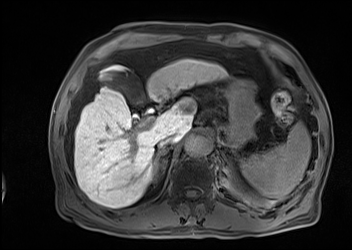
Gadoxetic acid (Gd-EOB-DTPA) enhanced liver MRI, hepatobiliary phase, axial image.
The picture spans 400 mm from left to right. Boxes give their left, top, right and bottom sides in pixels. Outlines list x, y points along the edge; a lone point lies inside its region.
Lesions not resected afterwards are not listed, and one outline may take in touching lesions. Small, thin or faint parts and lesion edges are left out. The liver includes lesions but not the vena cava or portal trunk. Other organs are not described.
{"liver": "outline (103, 88) (119, 93) (130, 113) (130, 126) (145, 130) (152, 130) (157, 117) (170, 110) (183, 97) (191, 97) (197, 102) (191, 127) (177, 142) (172, 143) (171, 137) (174, 135) (170, 134) (153, 145) (151, 176) (141, 195) (132, 203) (119, 207) (107, 206) (91, 199) (80, 187) (75, 169) (76, 129) (82, 111) (94, 101) and outline (186, 59) (217, 65) (226, 72) (226, 75) (222, 78) (195, 83) (186, 88) (181, 88) (176, 92) (171, 92) (165, 100) (154, 100) (149, 95) (149, 79) (162, 68)", "spleen": "outline (296, 125) (302, 125) (306, 130) (308, 145) (310, 146) (301, 176) (289, 192) (277, 197) (266, 196) (251, 185) (242, 174) (241, 163) (249, 158) (268, 156) (276, 150) (281, 149) (287, 143) (290, 133)", "hepatic lesion": "outline (185, 97) (191, 97) (197, 102) (196, 110) (191, 115) (182, 115) (178, 111) (177, 104); 25 mm across on this slice; hypointense to the surrounding liver"}